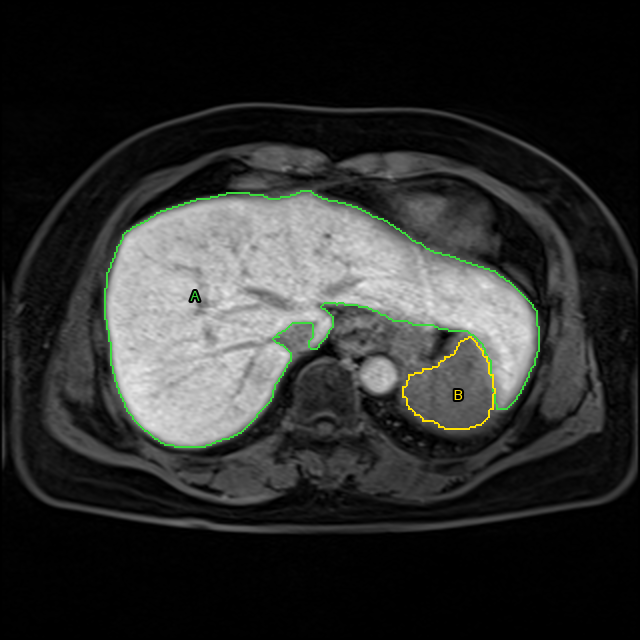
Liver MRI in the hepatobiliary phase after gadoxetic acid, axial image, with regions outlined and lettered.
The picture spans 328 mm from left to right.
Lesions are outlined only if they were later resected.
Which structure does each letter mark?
A: liver
B: spleen